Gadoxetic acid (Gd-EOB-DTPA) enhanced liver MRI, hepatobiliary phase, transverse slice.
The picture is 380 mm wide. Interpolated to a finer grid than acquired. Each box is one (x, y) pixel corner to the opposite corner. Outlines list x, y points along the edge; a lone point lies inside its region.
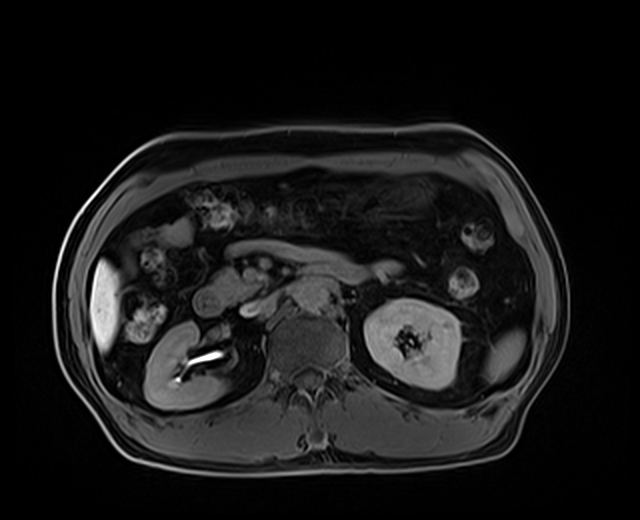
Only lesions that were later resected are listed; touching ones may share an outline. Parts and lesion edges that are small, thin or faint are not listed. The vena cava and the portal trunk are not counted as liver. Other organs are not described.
{"liver": "outline 100,260 105,260 119,276 117,331 105,351 96,347 90,323 90,292 96,264", "spleen": "outline 510,336 519,336 521,338 519,353 515,354 511,367 502,371 501,375 492,377 488,375 488,358 492,357 496,344", "right paraspinal muscle group": "outline 266,400 272,404 281,402 299,406 307,414 307,431 295,442 293,455 228,461 176,453 164,447 158,439 158,430 168,424 172,428 213,426 233,420", "left paraspinal muscle group": "outline 360,388 377,394 404,418 483,418 487,422 487,433 473,447 457,453 434,451 419,455 378,455 373,449 346,453 332,445 330,438 318,429 316,414 326,402 347,400"}
No resected lesion lies on this slice.